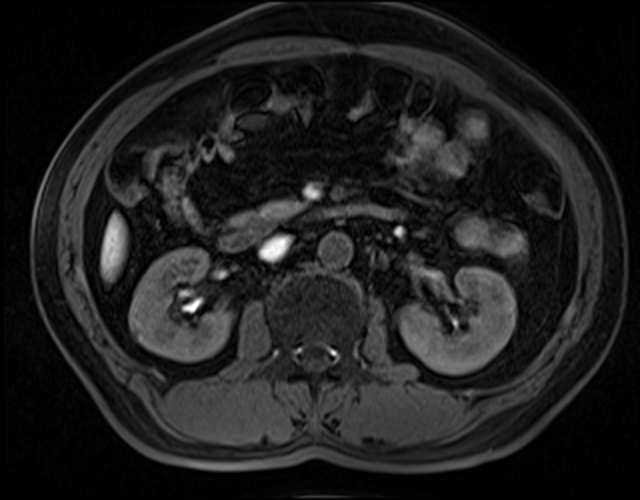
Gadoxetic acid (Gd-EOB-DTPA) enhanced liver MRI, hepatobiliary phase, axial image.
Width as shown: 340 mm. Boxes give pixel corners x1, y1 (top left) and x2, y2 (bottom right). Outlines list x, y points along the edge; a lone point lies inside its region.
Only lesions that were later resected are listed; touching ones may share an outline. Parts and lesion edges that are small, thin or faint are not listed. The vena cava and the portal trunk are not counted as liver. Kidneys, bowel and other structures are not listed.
The liver occupies x1=100 y1=210 x2=129 y2=283. The right paraspinal muscle group occupies x1=164 y1=378 x2=313 y2=447. The left paraspinal muscle group lies at x1=320 y1=380 x2=467 y2=445.
No resected lesion lies on this slice.